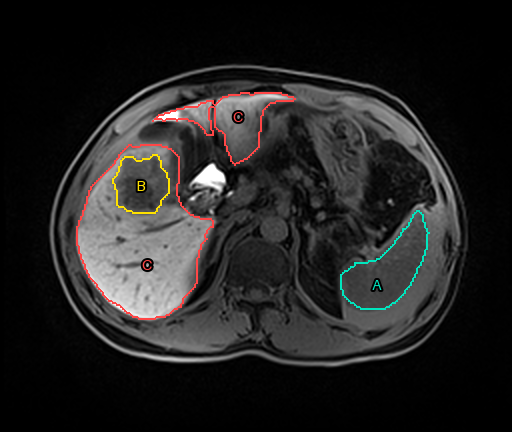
Preoperative liver MRI, hepatobiliary phase (gadoxetate), axial slice, with lettered outlines.
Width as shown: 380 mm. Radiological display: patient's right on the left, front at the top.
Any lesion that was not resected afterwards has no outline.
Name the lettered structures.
A: spleen
B: liver lesion (later resected)
C: liver